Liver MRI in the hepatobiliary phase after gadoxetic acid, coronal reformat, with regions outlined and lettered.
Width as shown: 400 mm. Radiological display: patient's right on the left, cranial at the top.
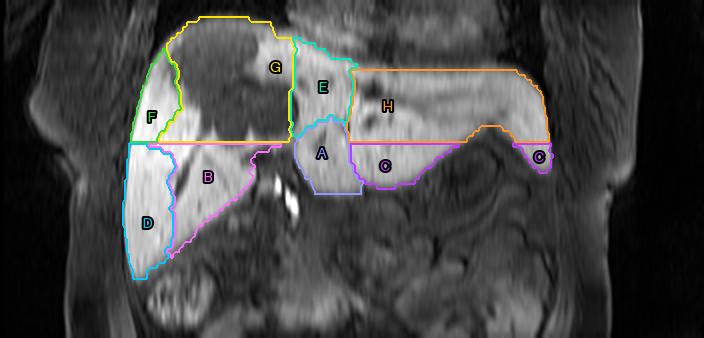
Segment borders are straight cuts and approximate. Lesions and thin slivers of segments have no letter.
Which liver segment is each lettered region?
A: segment 1
B: segment 5
C: segment 3
D: segment 6
E: segment 4
F: segment 7
G: segment 8
H: segment 2